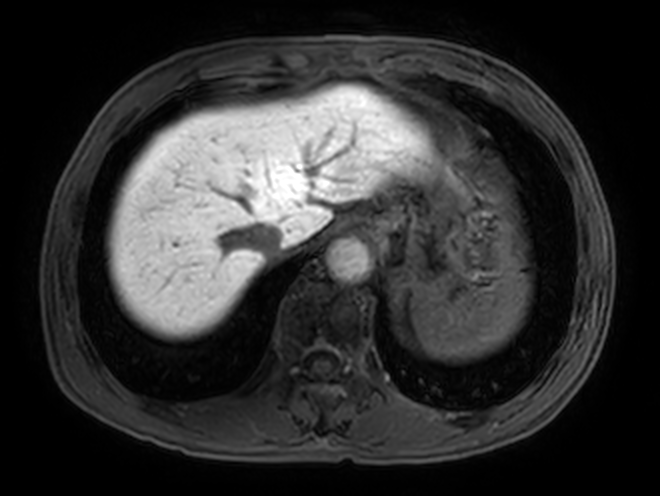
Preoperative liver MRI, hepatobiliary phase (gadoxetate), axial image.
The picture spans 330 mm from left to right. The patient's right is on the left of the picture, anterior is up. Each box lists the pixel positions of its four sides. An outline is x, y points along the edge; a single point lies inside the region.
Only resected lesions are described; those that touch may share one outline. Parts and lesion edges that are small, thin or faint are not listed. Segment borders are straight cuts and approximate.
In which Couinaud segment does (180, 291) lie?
Segment VII.
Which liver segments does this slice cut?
Segments I, II, IV, VII and VIII.
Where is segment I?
Outline (282, 202) (317, 202) (318, 204) (323, 204) (331, 210) (331, 219) (321, 229) (312, 233) (307, 239) (295, 245) (284, 247) (282, 245) (280, 232) (271, 223) (264, 221) (264, 216) (272, 208) (275, 208).